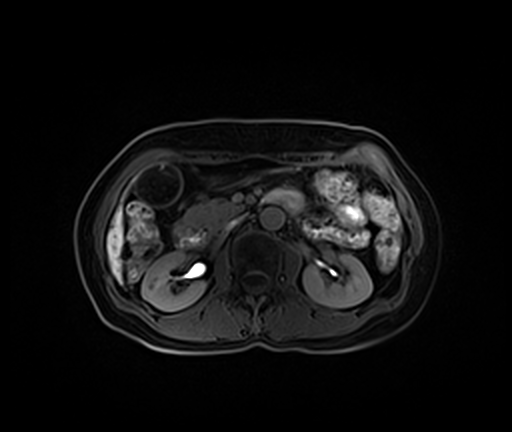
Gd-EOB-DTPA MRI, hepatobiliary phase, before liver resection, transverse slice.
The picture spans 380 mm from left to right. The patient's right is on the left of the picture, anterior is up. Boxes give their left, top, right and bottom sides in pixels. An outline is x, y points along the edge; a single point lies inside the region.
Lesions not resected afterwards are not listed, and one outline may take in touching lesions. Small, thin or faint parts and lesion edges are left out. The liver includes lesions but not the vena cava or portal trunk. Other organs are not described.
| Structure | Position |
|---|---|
| liver | outline (118, 216) (121, 220) (121, 247) (117, 256) (119, 260) (119, 279) (112, 271) (110, 254) (108, 253) (108, 234) (114, 227) (114, 220) |
| right back muscle group (paraspinal) | outline (216, 300) (225, 302) (228, 312) (239, 308) (249, 314) (249, 327) (245, 331) (239, 330) (243, 334) (241, 339) (184, 339) (158, 327) (158, 322) (198, 312) (199, 319) (203, 320) (202, 308) |
| left back muscle group (paraspinal) | outline (286, 302) (307, 306) (312, 318) (316, 317) (316, 312) (353, 314) (355, 323) (329, 335) (292, 335) (283, 339) (272, 339) (270, 332) (264, 327) (264, 312) (268, 308) (278, 306) (285, 312) |
No resected lesion lies on this slice.